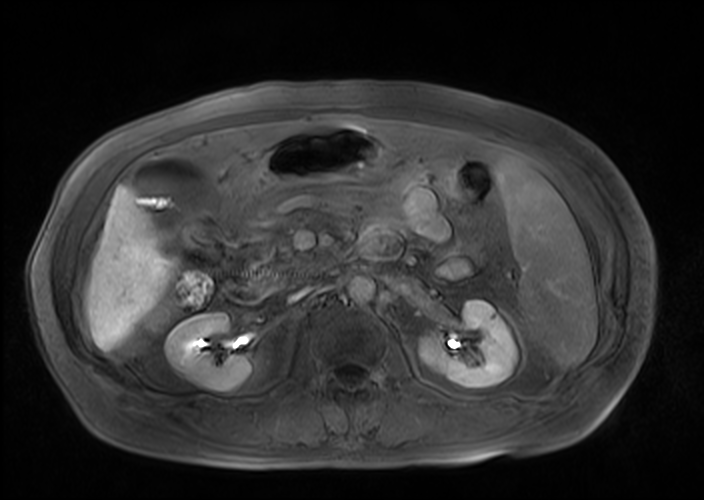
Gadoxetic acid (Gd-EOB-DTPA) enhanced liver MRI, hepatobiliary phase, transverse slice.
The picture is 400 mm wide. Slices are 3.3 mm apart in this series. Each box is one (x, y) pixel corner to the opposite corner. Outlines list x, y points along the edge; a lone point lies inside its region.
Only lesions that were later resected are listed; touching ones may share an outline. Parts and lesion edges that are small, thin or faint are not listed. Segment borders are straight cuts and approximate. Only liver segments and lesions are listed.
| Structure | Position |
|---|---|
| segment V | outline 118,186 127,188 131,199 151,220 155,245 171,268 171,279 165,289 150,285 98,251 102,243 102,226 |
| segment VI | outline 98,252 163,292 125,341 107,351 98,349 88,323 88,296 |